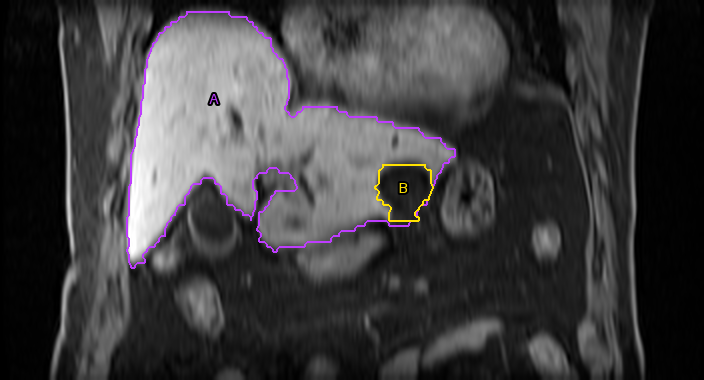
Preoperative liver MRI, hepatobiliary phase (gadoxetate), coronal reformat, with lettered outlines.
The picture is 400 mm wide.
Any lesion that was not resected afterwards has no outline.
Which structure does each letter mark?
A: liver
B: hepatic lesion (later resected)